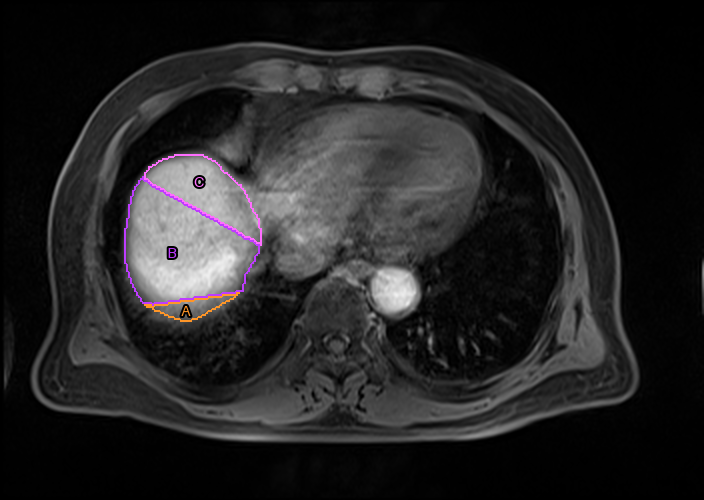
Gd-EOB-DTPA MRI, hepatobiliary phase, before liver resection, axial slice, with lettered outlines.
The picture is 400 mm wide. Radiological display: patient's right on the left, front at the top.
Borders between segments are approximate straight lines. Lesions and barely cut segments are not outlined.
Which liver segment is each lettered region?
A: segment VII (right posterior section, superior)
B: segment VIII (right anterior section, superior)
C: segment IV (left medial section)